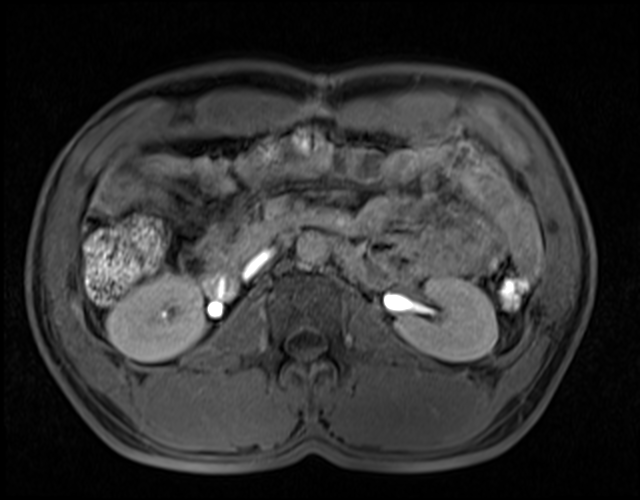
Preoperative liver MRI, hepatobiliary phase (gadoxetate), axial image.
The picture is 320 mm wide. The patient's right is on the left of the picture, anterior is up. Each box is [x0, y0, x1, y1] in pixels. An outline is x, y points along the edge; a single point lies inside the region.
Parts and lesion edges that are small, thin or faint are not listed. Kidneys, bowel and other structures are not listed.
Right paraspinal muscle group: outline 256,370 263,374 268,386 281,388 282,380 289,378 303,388 295,423 285,437 271,443 233,449 182,445 146,421 134,401 138,386 148,378 180,374 223,376. Left paraspinal muscle group: outline 362,362 415,366 424,372 450,376 463,372 487,398 485,419 469,433 433,443 380,443 352,437 330,421 318,403 316,384 326,374 333,374 333,385 345,390 354,368.